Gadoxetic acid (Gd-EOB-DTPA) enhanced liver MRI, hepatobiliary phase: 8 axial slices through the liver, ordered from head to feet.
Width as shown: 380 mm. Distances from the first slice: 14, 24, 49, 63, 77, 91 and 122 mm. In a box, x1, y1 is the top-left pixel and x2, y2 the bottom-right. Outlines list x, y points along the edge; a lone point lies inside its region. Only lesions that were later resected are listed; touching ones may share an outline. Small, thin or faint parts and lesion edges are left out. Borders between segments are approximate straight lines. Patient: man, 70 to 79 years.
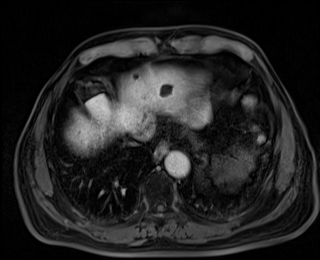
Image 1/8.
Seen here: S2, S4, S7 and S8.
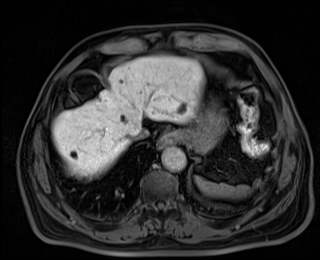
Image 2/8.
Seen here: S2, S4, S7 and S8.
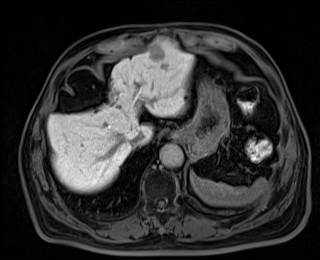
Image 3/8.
Seen here: S1, S2, S4, S7 and S8. Hepatic lesion at x1=148 y1=42 x2=165 y2=62, located in S2, measuring 26 mm on this slice, hypointense to the surrounding liver.
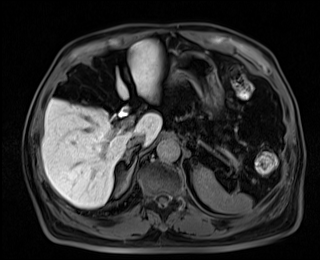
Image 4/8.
Seen here: S1, S3, S4, S5 and S6.
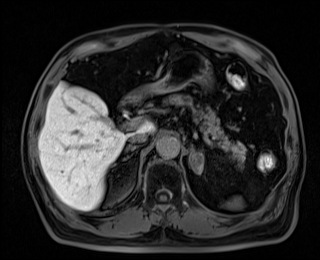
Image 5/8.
Seen here: S1, S4, S5 and S6.
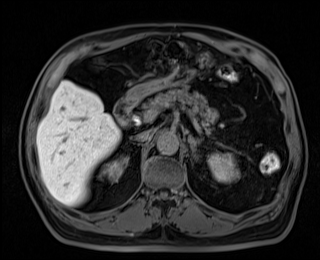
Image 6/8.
Seen here: S4, S5 and S6.
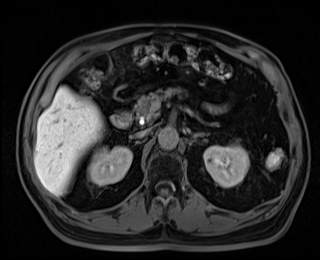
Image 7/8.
Seen here: S4, S5 and S6.
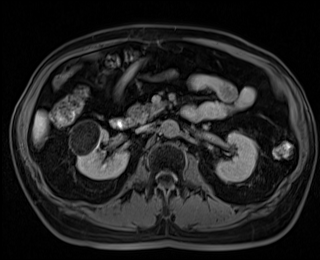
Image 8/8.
Seen here: the liver.
Impression: hepatic lesion in S2 and S3, up to 26 mm across; later resected. Pathology after resection: hepatocellular carcinoma. Pathology of the surrounding liver: fibrosis or cirrhosis.